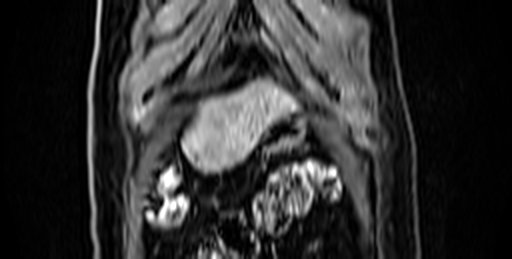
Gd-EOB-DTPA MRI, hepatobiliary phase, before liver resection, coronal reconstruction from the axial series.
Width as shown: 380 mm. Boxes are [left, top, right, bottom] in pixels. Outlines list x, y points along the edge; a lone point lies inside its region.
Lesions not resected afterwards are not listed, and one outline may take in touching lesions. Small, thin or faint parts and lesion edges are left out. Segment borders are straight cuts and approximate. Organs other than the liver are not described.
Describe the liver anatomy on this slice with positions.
Segment II (left lateral section, superior) lies at (258, 94). Segment III (left lateral section, inferior) lies at (217, 138).